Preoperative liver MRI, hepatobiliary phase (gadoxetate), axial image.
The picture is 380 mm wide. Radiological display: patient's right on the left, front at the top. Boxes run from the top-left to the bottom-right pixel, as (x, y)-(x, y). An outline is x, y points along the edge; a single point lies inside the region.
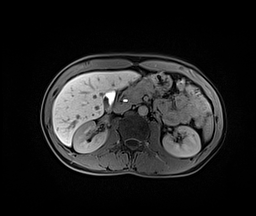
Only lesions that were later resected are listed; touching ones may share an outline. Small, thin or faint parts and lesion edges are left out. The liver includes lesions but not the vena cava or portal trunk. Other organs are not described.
The liver occupies outline (119, 71) (130, 71) (134, 72) (138, 75) (136, 78) (128, 81) (125, 85) (121, 87) (106, 89) (102, 94) (102, 113) (99, 116) (87, 120) (79, 125) (72, 134) (70, 145) (67, 145) (62, 142) (54, 130) (53, 108) (55, 100) (63, 87) (72, 79) (83, 74) (94, 72). The spleen is seen at (203, 115)-(213, 140). Right paraspinal muscle group (erector spinae): (77, 150)-(127, 169). The left paraspinal muscle group (erector spinae) is seen at (135, 154)-(189, 173).
This slice passes through no resected lesion.